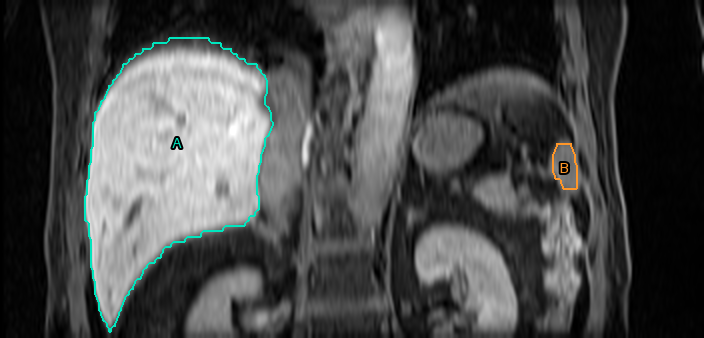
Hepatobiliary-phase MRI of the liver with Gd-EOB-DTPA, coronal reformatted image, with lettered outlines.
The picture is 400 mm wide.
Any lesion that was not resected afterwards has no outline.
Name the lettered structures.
A: liver
B: spleen